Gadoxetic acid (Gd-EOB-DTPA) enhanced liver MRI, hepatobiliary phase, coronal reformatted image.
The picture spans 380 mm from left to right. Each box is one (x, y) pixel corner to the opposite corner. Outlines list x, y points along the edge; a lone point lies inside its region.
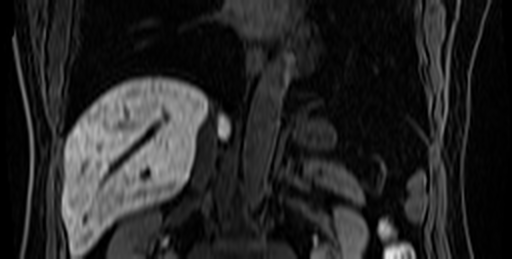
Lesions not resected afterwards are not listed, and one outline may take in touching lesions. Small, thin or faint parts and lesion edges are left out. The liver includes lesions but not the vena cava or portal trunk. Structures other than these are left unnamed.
The liver is seen at (62, 77) to (207, 258) and (218, 117) to (229, 137). The spleen is seen at (406, 174) to (427, 222).